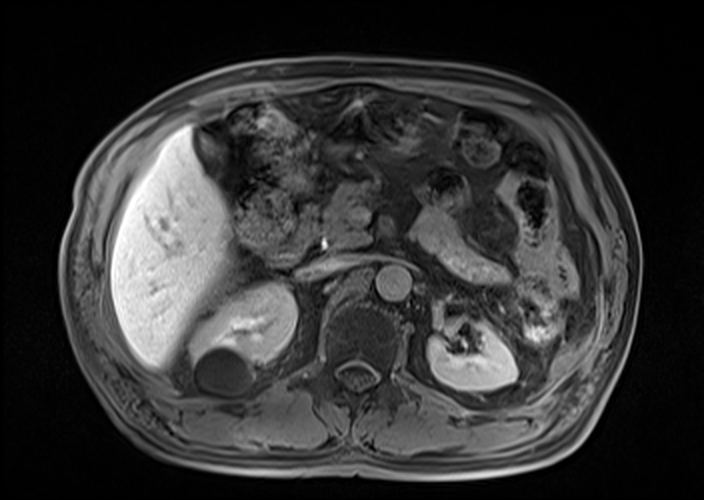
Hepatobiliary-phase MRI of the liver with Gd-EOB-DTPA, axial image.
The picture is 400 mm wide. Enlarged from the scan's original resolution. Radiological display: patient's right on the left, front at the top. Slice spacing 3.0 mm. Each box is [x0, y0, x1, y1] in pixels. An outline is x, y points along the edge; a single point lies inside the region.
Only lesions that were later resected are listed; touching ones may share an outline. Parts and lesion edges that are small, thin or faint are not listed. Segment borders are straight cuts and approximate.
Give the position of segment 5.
Outline 184,128 189,130 191,149 203,175 215,186 225,208 223,253 215,275 211,281 110,281 114,248 126,208 138,184 158,159 164,142.
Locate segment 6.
Outline 112,282 209,282 185,318 167,367 150,371 134,357 116,315.
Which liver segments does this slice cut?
Segments 5 and 6.
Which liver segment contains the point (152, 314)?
Segment 6.